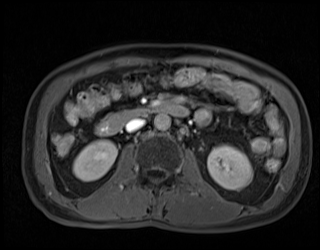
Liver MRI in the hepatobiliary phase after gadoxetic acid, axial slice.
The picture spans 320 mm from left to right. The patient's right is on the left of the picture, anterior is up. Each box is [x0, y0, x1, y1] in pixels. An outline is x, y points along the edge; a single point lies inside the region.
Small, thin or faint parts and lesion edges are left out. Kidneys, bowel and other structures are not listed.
The right paraspinal musculature is seen at outline 116,186 123,189 135,188 150,193 153,202 147,209 147,214 141,218 102,218 89,216 79,209 80,200. Left paraspinal musculature: outline 177,190 210,196 232,204 237,207 238,214 223,221 186,223 171,221 166,217 167,209 163,202 163,196 167,192.